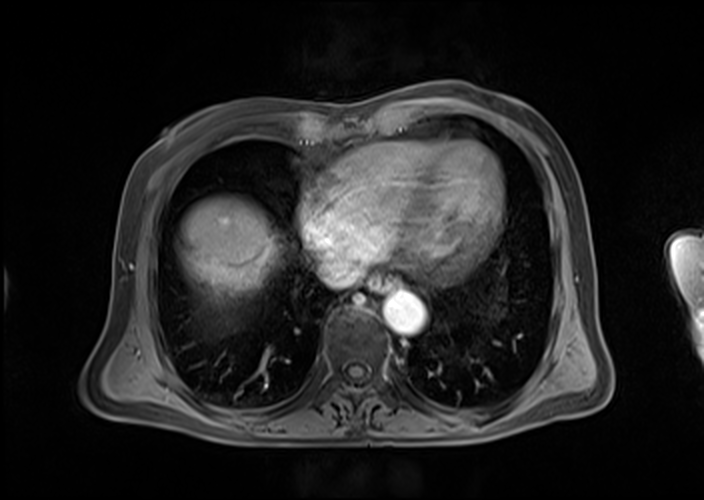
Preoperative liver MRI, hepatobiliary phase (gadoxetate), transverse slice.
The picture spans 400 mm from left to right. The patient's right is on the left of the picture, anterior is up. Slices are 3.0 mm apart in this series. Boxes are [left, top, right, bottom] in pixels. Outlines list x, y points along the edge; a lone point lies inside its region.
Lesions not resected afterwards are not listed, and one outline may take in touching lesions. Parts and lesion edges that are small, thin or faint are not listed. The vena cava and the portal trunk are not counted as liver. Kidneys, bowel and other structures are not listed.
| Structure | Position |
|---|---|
| liver | outline 226,198 245,202 259,212 261,225 271,242 271,255 255,283 231,293 218,293 198,285 190,277 182,257 182,228 200,202 |
| liver lesion | outline 226,198 255,208 267,232 265,247 243,263 214,263 200,255 186,237 186,220 200,202; measuring 48 mm on this slice |